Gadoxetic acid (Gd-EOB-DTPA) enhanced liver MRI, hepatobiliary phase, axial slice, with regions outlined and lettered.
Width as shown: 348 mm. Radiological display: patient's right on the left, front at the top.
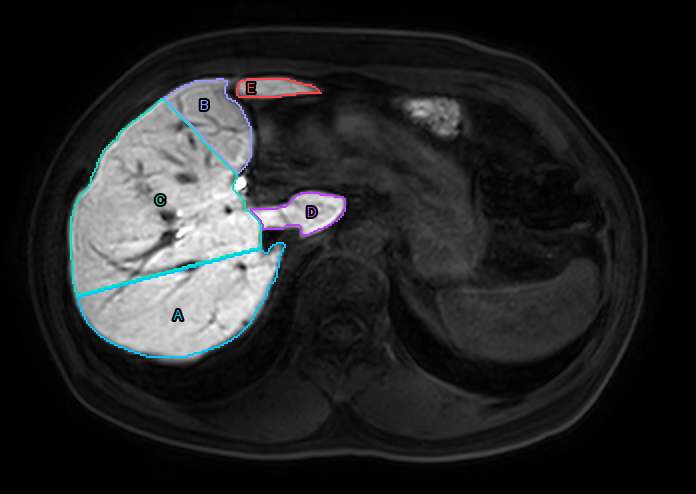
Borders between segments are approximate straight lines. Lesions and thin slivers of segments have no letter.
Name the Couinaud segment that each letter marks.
A: segment VII
B: segment IV
C: segment VIII
D: segment I
E: segment III